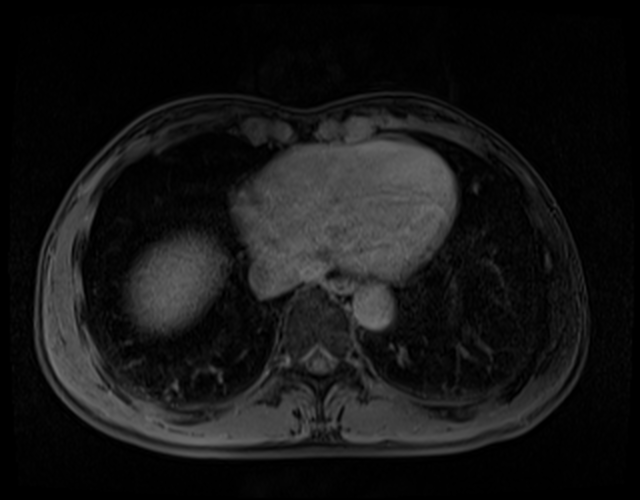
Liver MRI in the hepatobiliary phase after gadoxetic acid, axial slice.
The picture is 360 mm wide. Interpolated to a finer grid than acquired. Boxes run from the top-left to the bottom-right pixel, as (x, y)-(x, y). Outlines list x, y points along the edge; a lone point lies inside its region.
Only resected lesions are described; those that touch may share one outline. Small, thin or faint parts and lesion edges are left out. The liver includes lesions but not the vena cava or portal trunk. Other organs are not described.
Findings:
- Liver: (138, 240)-(211, 319)
No resected lesion lies on this slice.